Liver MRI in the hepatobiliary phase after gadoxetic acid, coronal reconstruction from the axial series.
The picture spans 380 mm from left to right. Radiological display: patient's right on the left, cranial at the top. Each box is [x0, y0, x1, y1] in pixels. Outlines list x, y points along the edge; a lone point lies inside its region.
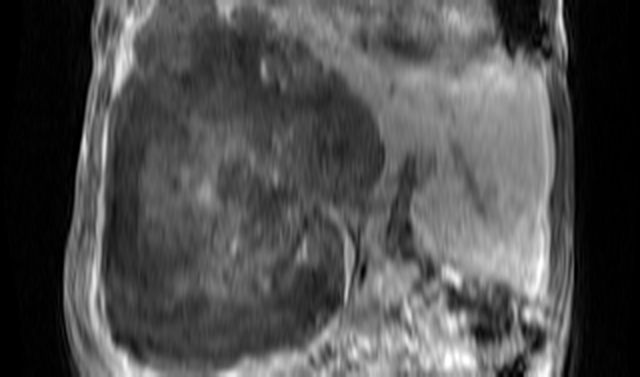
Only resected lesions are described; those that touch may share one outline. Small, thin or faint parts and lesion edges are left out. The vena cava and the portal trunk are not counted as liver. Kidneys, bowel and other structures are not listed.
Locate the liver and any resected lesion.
The liver occupies [90, 0, 557, 376]. Lesion: [94, 0, 395, 376], longest diameter 243 mm here.